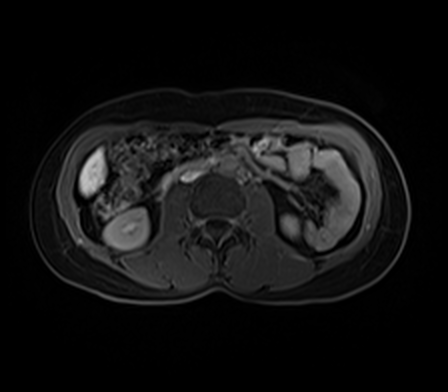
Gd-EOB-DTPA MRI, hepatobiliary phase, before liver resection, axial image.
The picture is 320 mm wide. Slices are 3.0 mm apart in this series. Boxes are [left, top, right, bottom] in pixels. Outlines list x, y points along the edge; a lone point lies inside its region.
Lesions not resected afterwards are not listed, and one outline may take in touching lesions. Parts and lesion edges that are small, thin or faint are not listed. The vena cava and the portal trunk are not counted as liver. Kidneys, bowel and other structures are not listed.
{"liver": "outline 98,150 103,154 103,179 91,193 84,193 80,187 80,176 86,162", "right paraspinal muscle group": "outline 176,238 179,241 175,245 181,246 190,262 190,246 205,246 211,250 213,271 205,281 183,289 170,281 168,287 146,281 120,263 122,256 151,254 166,240", "left paraspinal muscle group": "outline 260,236 275,238 294,254 311,260 313,271 301,283 285,289 272,289 269,283 264,283 255,291 246,291 232,285 226,273 226,254 234,246 247,248 257,244"}